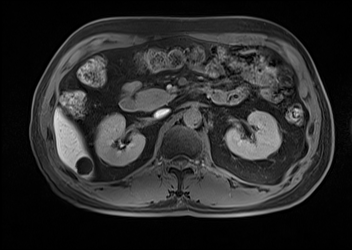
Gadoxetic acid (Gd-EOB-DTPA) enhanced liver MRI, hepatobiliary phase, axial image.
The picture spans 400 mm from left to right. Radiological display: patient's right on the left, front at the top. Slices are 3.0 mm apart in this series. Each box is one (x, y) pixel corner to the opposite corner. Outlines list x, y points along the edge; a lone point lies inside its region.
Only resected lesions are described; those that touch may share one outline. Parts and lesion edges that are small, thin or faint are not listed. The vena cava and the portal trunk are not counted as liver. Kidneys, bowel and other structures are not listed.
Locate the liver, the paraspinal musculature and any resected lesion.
Liver: (54, 108) to (93, 177). Right paraspinal musculature: (96, 172) to (176, 203). Left paraspinal musculature: (184, 174) to (265, 205).